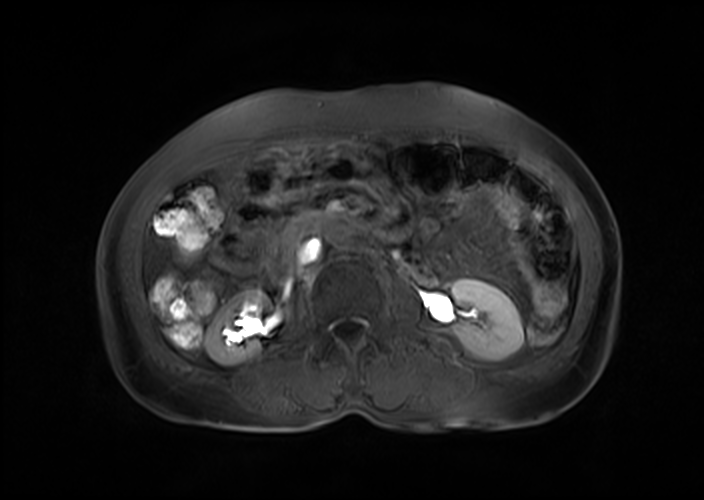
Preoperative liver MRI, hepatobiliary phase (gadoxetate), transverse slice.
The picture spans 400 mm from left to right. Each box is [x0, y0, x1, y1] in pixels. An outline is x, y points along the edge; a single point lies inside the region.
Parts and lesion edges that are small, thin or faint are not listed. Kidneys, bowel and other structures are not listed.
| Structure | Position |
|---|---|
| right paraspinal musculature | (279, 386) |
| left paraspinal musculature | (405, 376) |